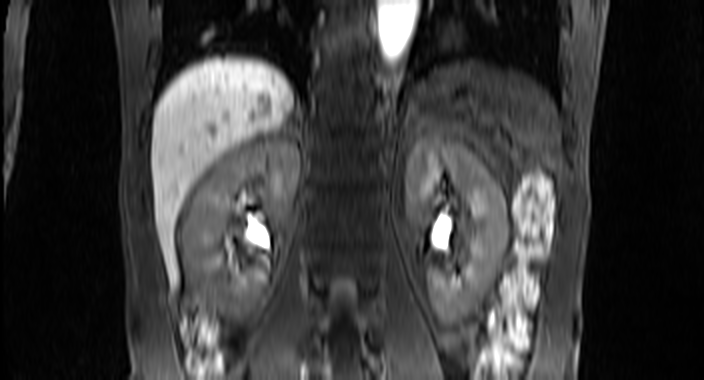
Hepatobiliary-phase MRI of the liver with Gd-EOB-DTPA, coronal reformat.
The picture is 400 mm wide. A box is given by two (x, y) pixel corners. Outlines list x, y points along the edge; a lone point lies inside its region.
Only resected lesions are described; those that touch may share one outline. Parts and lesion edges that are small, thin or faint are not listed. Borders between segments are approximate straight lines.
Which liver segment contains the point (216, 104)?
Couinaud segment VII.
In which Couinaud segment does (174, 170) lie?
Couinaud segment VI.
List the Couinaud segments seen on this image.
Couinaud segments VI and VII.